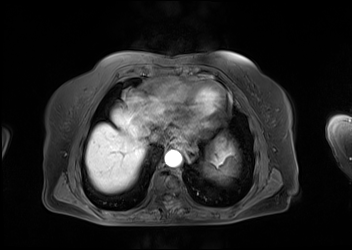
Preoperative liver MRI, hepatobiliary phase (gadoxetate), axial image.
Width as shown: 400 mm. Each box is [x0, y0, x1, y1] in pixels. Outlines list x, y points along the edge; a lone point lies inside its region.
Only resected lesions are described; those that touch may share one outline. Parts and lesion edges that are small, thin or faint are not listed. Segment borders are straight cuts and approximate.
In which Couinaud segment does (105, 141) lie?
S8.
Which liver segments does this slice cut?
S7 and S8.
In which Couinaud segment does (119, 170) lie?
S7.